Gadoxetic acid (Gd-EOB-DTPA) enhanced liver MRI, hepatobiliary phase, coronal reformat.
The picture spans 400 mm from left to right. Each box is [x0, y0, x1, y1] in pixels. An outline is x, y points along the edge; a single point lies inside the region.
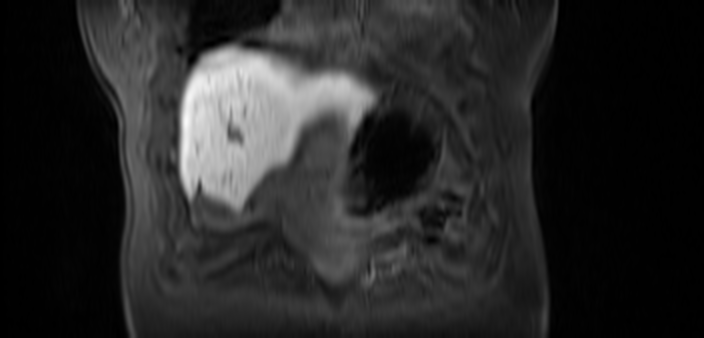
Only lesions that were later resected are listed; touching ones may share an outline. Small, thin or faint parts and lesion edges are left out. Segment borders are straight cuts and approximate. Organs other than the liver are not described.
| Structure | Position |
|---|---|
| segment 2 | outline 274,69 277,74 281,69 284,69 287,74 342,74 345,79 350,79 353,85 361,85 363,90 374,90 375,93 261,94 262,85 266,83 266,75 272,74 |
| segment 3 | outline 202,190 250,190 251,194 242,210 233,210 222,200 207,200 and outline 262,95 373,95 373,98 369,109 361,112 354,126 347,126 344,120 303,120 293,138 295,151 287,154 284,163 277,163 266,173 266,107 |
| segment 4 | outline 210,48 258,53 273,69 265,75 265,83 259,91 265,107 265,173 258,184 183,184 178,178 184,91 188,88 188,75 194,72 198,59 |
This slice passes through no resected lesion.